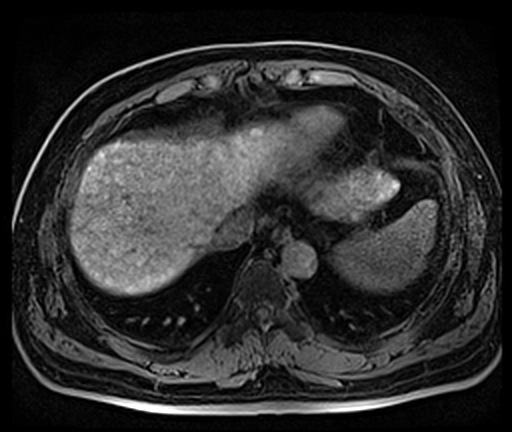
Liver MRI in the hepatobiliary phase after gadoxetic acid, axial slice.
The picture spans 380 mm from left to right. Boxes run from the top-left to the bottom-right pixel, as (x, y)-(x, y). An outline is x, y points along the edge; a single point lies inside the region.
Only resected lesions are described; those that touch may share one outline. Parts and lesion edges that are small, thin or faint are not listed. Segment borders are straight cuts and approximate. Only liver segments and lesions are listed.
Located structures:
- Segment II: outline (266, 124) (277, 124) (285, 128) (291, 136) (287, 169) (281, 177) (258, 185) (243, 201) (236, 201) (218, 221) (194, 140) (215, 138) (227, 142) (230, 136) (243, 132) (246, 128) and outline (360, 170) (373, 170) (393, 180) (395, 187) (389, 197) (360, 209) (355, 215) (341, 217) (324, 215) (312, 207) (312, 190) (316, 184) (335, 182)
- Segment IV: outline (144, 140) (195, 142) (217, 218) (215, 223) (86, 171) (102, 148) (116, 142)
- Segment VII: outline (186, 248) (197, 248) (195, 257) (175, 277) (155, 289) (141, 293) (110, 291) (98, 285) (82, 267) (84, 264)
- Segment VIII: outline (86, 172) (215, 224) (209, 239) (197, 247) (82, 265) (72, 245) (70, 228) (72, 212)
No lesion that was later resected is cut by this slice.